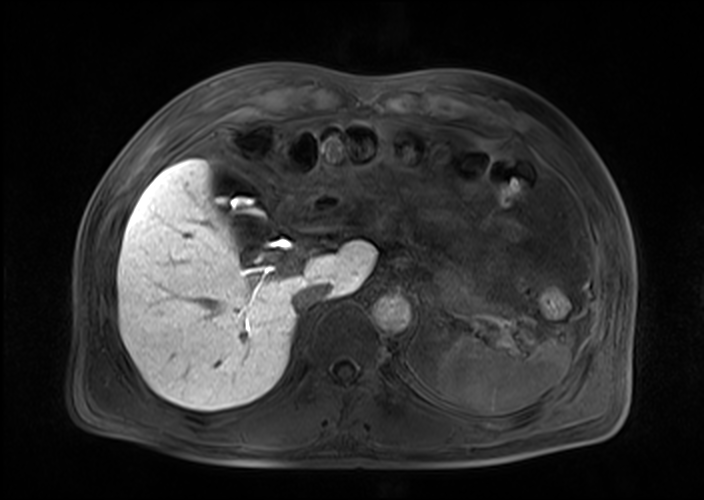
Gd-EOB-DTPA MRI, hepatobiliary phase, before liver resection, axial slice.
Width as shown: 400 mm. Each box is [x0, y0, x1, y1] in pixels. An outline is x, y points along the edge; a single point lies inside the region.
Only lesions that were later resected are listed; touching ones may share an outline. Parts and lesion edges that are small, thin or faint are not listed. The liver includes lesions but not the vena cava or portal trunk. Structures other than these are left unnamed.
{"liver": "outline 188,160 207,164 207,201 227,228 239,265 254,284 297,278 310,260 335,254 352,240 363,240 375,250 369,273 351,293 328,297 332,284 318,283 300,287 291,296 295,317 281,375 255,399 219,409 186,407 152,389 120,331 118,262 126,226 146,188 162,172", "spleen": "[440, 342, 569, 411]"}
This slice passes through no resected lesion.